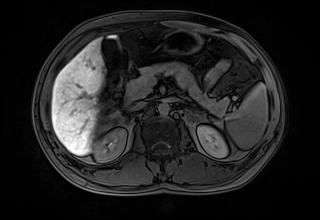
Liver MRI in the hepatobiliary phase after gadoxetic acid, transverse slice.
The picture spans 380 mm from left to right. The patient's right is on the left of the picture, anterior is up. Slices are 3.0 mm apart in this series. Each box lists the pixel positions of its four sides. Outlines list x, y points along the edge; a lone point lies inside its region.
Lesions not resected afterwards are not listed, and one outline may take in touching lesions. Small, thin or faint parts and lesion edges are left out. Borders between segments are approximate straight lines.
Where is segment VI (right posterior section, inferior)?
Outline (54, 90) (81, 91) (94, 95) (96, 113) (90, 133) (88, 152) (84, 154) (72, 152) (56, 134) (52, 121) (52, 100).
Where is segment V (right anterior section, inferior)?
Outline (97, 39) (100, 40) (99, 52) (103, 62) (103, 67) (102, 80) (95, 94) (81, 90) (54, 89) (56, 78) (63, 68) (88, 44).
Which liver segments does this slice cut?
Segments V and VI.
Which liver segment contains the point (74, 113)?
Segment VI (right posterior section, inferior).